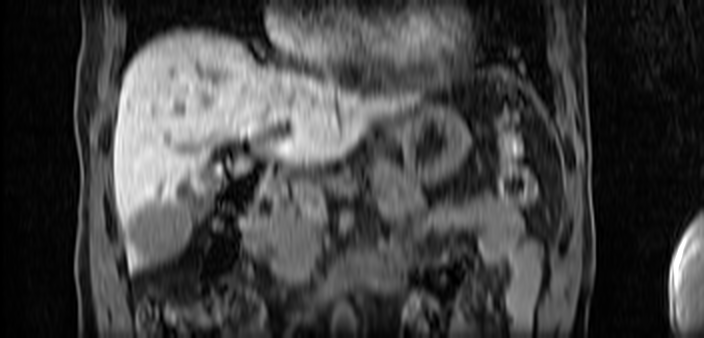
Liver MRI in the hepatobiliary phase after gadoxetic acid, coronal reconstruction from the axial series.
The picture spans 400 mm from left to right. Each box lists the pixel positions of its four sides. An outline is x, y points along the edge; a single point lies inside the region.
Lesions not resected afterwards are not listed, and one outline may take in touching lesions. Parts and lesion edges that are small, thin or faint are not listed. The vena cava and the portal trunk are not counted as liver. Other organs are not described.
The liver occupies outline (175, 26) (204, 26) (232, 37) (261, 69) (332, 79) (359, 100) (415, 104) (410, 110) (375, 110) (373, 125) (338, 163) (283, 168) (286, 159) (278, 152) (211, 152) (206, 163) (179, 175) (175, 199) (191, 212) (185, 246) (129, 274) (112, 188) (118, 96) (128, 59) (143, 42). The hepatic lesion lies at left=128, top=206, right=191, bottom=263, 39 mm across on this slice, darker than the surrounding parenchyma.